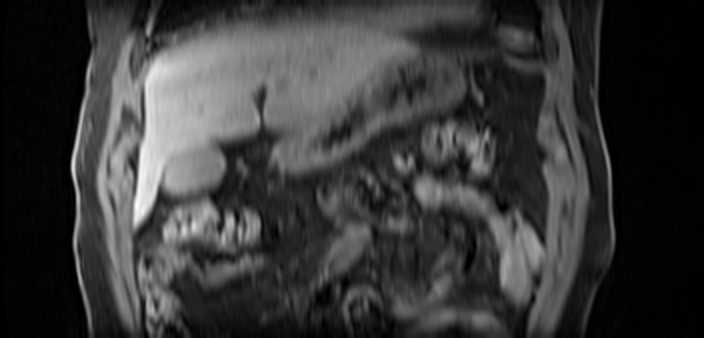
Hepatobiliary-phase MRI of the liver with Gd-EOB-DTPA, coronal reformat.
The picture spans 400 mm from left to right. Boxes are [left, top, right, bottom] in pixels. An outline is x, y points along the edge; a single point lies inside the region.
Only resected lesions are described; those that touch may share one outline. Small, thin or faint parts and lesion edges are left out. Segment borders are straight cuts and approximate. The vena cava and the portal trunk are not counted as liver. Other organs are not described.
The liver is seen at outline 251,16 398,32 417,43 417,56 385,62 354,94 306,126 267,126 268,91 257,89 257,130 173,152 145,220 135,226 146,80 154,59 175,42 190,42 206,32 209,21 248,21.